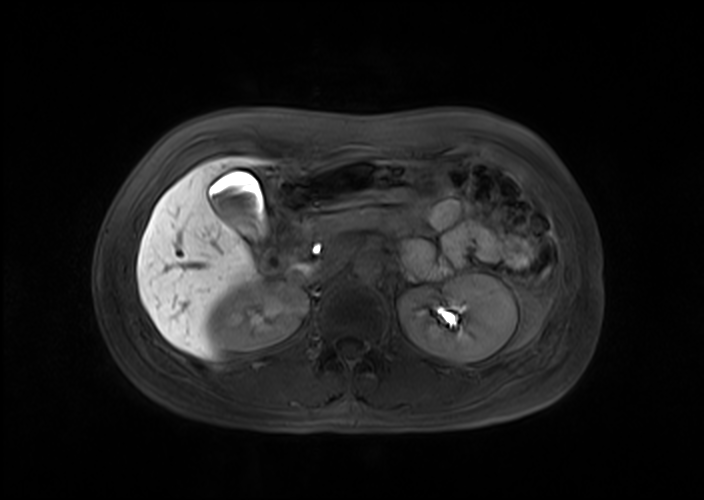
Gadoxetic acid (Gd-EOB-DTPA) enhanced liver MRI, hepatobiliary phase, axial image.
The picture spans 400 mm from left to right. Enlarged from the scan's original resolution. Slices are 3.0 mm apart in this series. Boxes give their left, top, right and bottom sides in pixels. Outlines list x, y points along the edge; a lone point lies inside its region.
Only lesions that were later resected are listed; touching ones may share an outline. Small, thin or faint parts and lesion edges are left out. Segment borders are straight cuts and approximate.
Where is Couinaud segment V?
left=136, top=160, right=253, bottom=307.
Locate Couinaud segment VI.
Outline (248, 270) (255, 270) (255, 279) (230, 289) (207, 316) (207, 335) (215, 346) (215, 359) (202, 359) (174, 347) (148, 313) (148, 308) (154, 304).
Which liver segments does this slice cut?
Couinaud segments IV, V and VI.
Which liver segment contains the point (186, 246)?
Couinaud segment V.